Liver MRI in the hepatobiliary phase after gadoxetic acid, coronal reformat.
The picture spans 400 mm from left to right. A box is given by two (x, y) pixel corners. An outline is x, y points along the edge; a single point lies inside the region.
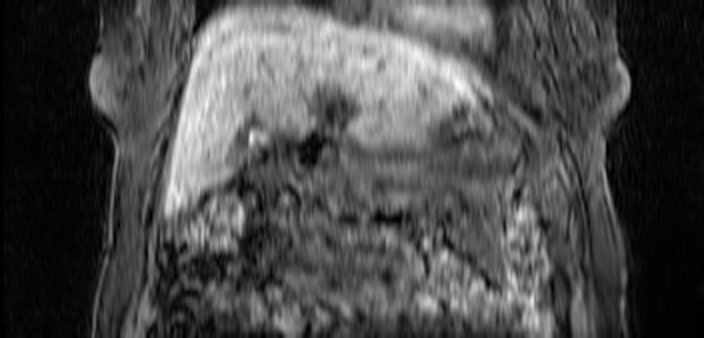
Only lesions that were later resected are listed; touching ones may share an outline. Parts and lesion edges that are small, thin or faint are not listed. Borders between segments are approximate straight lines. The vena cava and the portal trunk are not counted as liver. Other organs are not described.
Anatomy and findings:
- Liver: outline (253, 5) (398, 32) (426, 42) (431, 53) (472, 58) (489, 85) (481, 91) (483, 104) (449, 115) (416, 152) (349, 147) (342, 133) (360, 112) (348, 105) (319, 110) (312, 136) (285, 136) (251, 115) (229, 149) (237, 172) (165, 216) (172, 143) (196, 43) (224, 11)
No resected lesion lies on this slice.